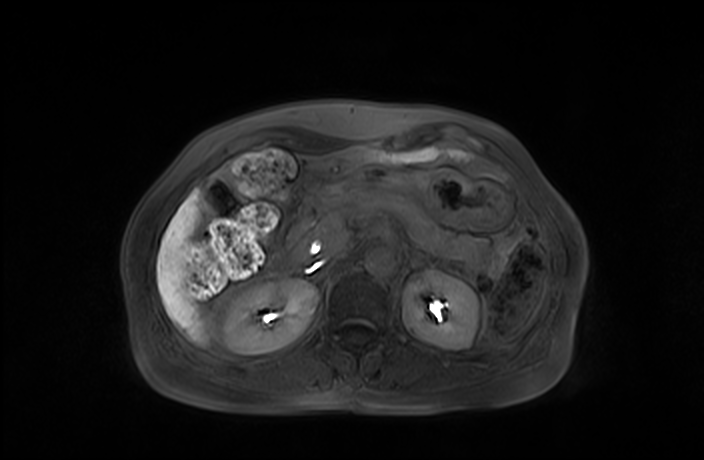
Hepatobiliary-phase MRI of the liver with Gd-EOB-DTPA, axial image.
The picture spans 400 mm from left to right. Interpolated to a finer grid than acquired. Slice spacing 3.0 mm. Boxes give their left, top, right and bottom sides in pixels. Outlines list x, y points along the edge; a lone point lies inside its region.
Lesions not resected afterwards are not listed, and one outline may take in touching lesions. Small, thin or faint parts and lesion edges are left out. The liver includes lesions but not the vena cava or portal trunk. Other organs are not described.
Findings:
- Liver: outline (196, 190) (197, 193) (189, 212) (185, 237) (181, 242) (181, 251) (179, 252) (181, 287) (197, 324) (188, 329) (182, 327) (175, 319) (172, 319) (164, 309) (164, 302) (158, 291) (158, 256) (168, 226) and outline (422, 148) (439, 148) (439, 155) (431, 163) (394, 163) (378, 157) (378, 154) (415, 152)
- Spleen: outline (524, 244) (541, 248) (547, 262) (547, 277) (539, 299) (517, 335) (513, 339) (500, 339) (492, 335) (488, 327) (490, 300) (500, 274)
- Right back muscle group (paraspinal): (292, 373)
- Left back muscle group (paraspinal): (419, 371)
No lesion that was later resected is cut by this slice.